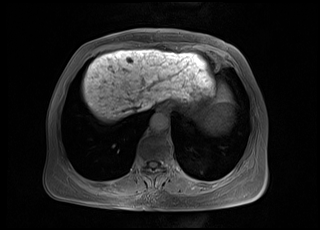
Preoperative liver MRI, hepatobiliary phase (gadoxetate), axial slice.
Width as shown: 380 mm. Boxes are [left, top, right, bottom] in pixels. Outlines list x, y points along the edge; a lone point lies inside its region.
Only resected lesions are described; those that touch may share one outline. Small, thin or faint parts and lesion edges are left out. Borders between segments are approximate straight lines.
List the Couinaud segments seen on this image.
S1, S2, S4, S7 and S8.
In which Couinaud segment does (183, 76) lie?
S2.
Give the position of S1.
Outline 142,99 148,99 149,100 152,101 153,103 149,108 145,109 144,110 142,110 141,109 141,107 138,104 138,102 140,101.
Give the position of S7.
Outline 125,109 129,109 130,112 111,120 104,120 97,115 96,115 94,112 101,112 102,111 110,111 111,110 124,110.